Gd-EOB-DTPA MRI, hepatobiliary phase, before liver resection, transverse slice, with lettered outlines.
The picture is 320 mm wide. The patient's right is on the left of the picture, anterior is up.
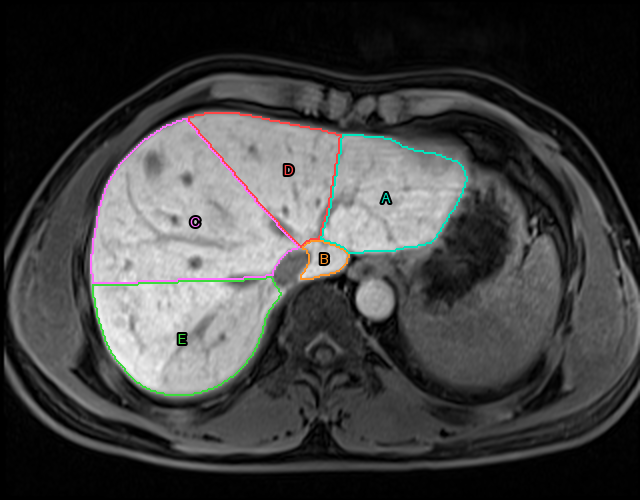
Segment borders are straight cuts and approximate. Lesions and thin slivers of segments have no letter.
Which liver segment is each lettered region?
A: segment 2
B: segment 1
C: segment 8
D: segment 4
E: segment 7